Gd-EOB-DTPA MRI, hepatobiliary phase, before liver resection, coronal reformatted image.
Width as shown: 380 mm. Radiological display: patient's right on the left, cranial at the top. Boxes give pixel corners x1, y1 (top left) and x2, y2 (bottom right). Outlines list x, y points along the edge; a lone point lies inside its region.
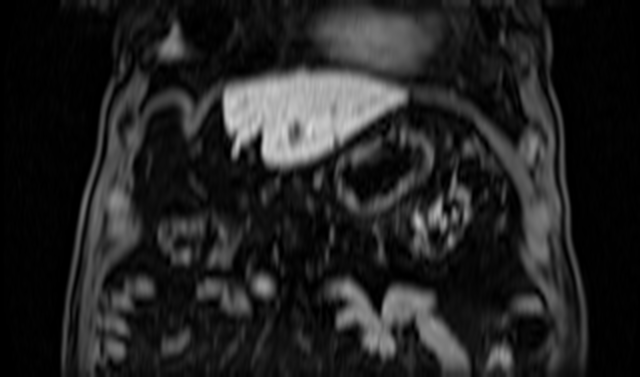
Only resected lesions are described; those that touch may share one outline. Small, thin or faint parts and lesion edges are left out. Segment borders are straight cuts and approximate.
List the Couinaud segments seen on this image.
Couinaud segments II, III and IV.
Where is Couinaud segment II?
Outline 319,65 364,65 367,71 416,71 417,75 401,78 401,86 407,95 405,104 399,105 396,111 387,111 376,123 279,123 278,119 300,98 306,71 316,71.
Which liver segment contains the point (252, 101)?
Couinaud segment IV.